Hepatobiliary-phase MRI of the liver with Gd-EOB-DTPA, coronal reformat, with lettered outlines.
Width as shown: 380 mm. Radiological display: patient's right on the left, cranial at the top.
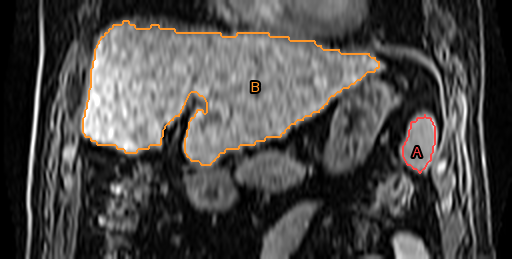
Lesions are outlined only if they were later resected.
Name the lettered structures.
A: spleen
B: liver